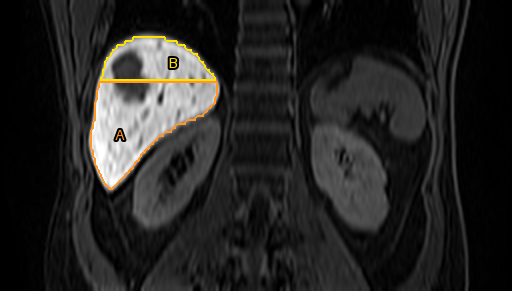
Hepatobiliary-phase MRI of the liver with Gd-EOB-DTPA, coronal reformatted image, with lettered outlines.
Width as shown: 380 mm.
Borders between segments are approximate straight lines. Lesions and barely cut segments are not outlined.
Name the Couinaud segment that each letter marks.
A: segment 6
B: segment 7